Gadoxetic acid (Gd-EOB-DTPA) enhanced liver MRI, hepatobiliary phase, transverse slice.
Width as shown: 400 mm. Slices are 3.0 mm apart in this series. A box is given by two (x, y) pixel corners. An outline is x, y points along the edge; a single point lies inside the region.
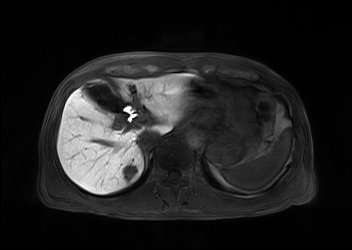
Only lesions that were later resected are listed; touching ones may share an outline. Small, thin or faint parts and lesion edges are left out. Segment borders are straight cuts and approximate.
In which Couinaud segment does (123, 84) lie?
Segment 4.
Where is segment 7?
Outline (130, 142) (137, 142) (141, 151) (143, 158) (142, 173) (135, 182) (108, 194) (92, 193) (74, 181) (64, 170) (57, 148) (57, 146) (64, 145).
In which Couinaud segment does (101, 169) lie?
Segment 7.
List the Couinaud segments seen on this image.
Segments 1, 3, 4, 7 and 8.
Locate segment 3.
Outline (179, 73) (194, 74) (195, 77) (186, 84) (186, 107) (182, 117) (175, 124) (169, 124) (156, 118) (150, 110) (141, 103) (137, 95) (136, 85) (137, 81) (140, 79) (157, 78).